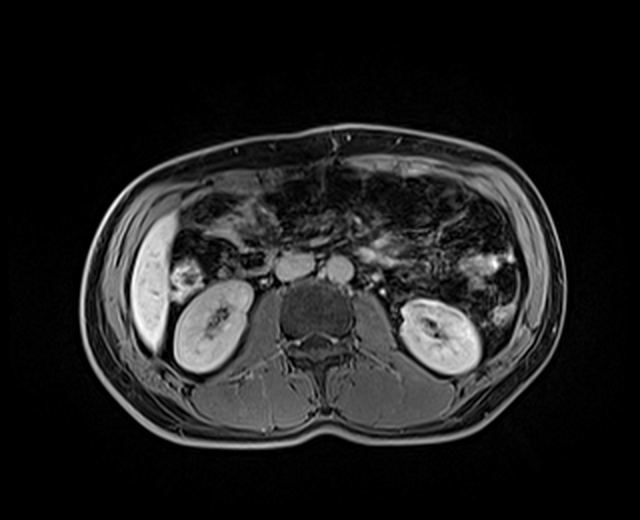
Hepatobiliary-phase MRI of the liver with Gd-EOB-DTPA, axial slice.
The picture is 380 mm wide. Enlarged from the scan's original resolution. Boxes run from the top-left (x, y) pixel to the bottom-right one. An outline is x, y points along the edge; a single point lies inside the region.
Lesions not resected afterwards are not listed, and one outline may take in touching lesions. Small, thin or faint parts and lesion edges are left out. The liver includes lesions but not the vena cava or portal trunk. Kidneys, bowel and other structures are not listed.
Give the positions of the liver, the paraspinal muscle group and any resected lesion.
The liver is seen at outline 174,210 179,212 179,219 167,246 167,317 161,343 152,349 140,337 136,327 130,290 146,236 158,220. Right paraspinal muscle group: outline 270,368 283,368 290,374 305,374 313,384 315,407 307,419 293,427 250,429 226,425 202,413 194,403 196,388 239,384. The left paraspinal muscle group lies at outline 360,362 368,368 387,370 400,378 449,382 453,399 435,417 417,423 384,425 354,421 332,405 326,393 326,378 334,370 357,366.